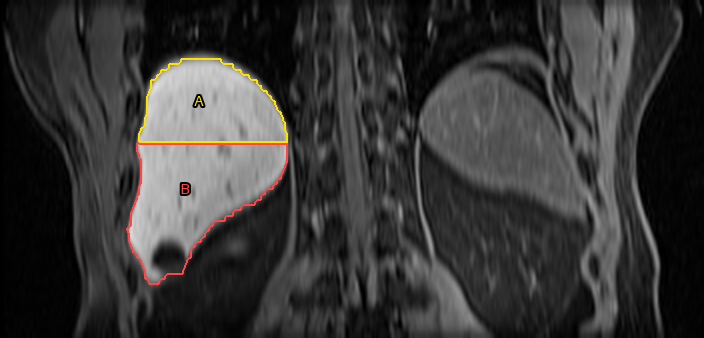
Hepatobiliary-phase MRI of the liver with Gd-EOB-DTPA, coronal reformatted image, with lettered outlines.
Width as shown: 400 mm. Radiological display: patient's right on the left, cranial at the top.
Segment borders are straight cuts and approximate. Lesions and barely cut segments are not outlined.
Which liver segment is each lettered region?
A: S7
B: S6